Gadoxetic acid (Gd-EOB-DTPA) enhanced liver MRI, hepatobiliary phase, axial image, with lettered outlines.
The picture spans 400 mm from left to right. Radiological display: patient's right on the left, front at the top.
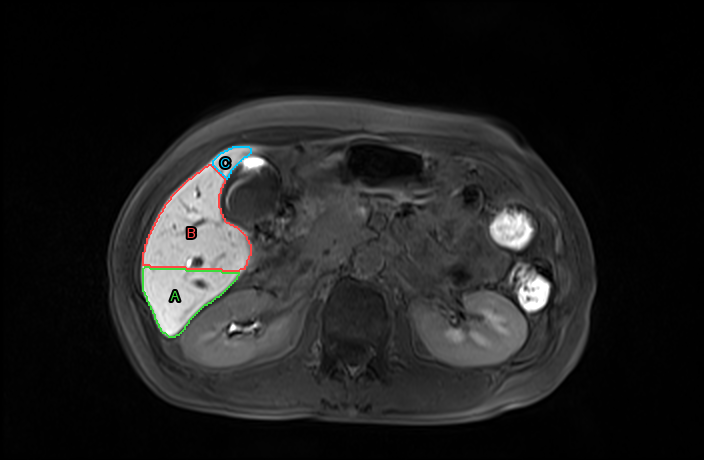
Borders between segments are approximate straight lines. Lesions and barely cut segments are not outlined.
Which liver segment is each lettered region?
A: Couinaud segment VI
B: Couinaud segment V
C: Couinaud segment IV